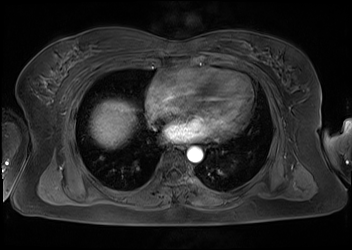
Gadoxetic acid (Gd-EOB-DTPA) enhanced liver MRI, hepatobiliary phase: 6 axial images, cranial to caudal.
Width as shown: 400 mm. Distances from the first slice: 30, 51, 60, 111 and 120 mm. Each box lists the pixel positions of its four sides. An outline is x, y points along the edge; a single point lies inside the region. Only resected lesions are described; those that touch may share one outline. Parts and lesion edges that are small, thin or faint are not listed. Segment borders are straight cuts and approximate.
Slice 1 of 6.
Shows segments VII and VIII. Liver lesion at left=92, top=103, right=137, bottom=143, lying in segment VII, partly also segment VIII, 53 mm across on this slice.
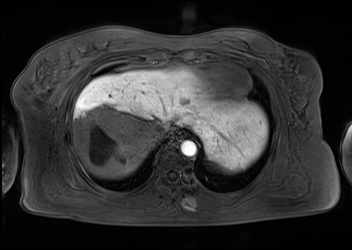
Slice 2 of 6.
Shows segments II, IV, VII and VIII. Liver lesion at left=71, top=104, right=157, bottom=175, located in segment VII, longest diameter 99 mm here, hypointense to the surrounding liver.
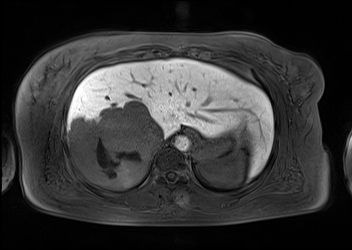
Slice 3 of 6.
Shows segments I, II, IV, VII and VIII. Liver lesion at left=66, top=101, right=162, bottom=188, located in segment VII, partly also segment VIII, measuring 109 mm on this slice, hypointense relative to the liver.
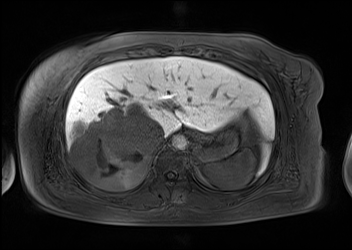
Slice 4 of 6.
Shows segments I, II, IV, VII and VIII. Liver lesion at left=68, top=104, right=159, bottom=190, in segment VII, measuring 105 mm on this slice, darker than the surrounding parenchyma.
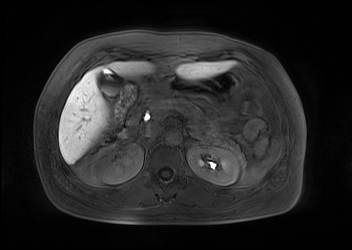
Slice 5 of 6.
Shows segments III, IV, V and VI. Liver lesion at outline (92, 154) (93, 154) (93, 155) (91, 159) (91, 167) (93, 173) (99, 179) (98, 182) (95, 184) (91, 182) (86, 182) (80, 175) (72, 168) (73, 164) (76, 164) (78, 161) (84, 159), lying in segment VI, measuring 36 mm on this slice, hypointense to the surrounding liver.
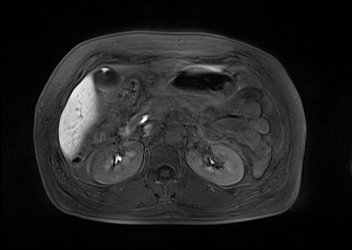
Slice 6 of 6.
Shows segments V and VI.
Overall: liver lesion in segment VII, partly also segment VI, up to 110 mm across; later resected. Pathology result on record: hepatic hemangioma.